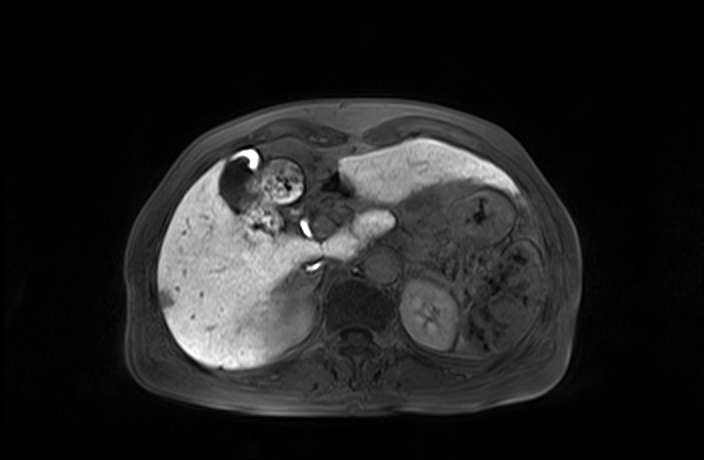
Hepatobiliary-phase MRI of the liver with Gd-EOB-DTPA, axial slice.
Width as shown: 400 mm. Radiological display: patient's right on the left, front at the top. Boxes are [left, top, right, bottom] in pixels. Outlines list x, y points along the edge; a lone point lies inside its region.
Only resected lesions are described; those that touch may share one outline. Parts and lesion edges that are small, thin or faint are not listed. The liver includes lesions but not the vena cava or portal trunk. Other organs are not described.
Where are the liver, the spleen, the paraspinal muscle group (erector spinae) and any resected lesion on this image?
The liver is seen at outline 224,158 225,163 217,174 217,193 240,222 251,226 256,236 299,236 313,242 313,249 283,276 263,302 257,325 265,342 265,361 257,367 241,369 202,363 188,355 178,345 158,299 158,258 164,249 168,228 192,186 and outline 376,208 389,210 395,218 395,223 385,233 366,235 365,245 358,247 353,257 332,257 326,255 320,249 320,244 324,240 342,230 355,234 356,232 352,229 352,220 358,214 and outline 416,138 437,140 501,168 513,180 517,193 489,183 456,179 422,183 397,201 384,201 360,195 354,184 338,171 340,160 346,156 379,152. Spleen: outline 516,246 527,246 537,262 537,301 529,323 509,345 480,351 464,335 468,304 476,297 478,284 484,276 510,248. The right paraspinal muscle group (erector spinae) lies at (299, 377). The left paraspinal muscle group (erector spinae) lies at (410, 373). Liver lesion: outline 162,288 168,294 171,294 173,296 173,303 169,307 164,307 160,303 160,300 158,299 158,292, 11 mm across on this slice, hypointense relative to the liver.